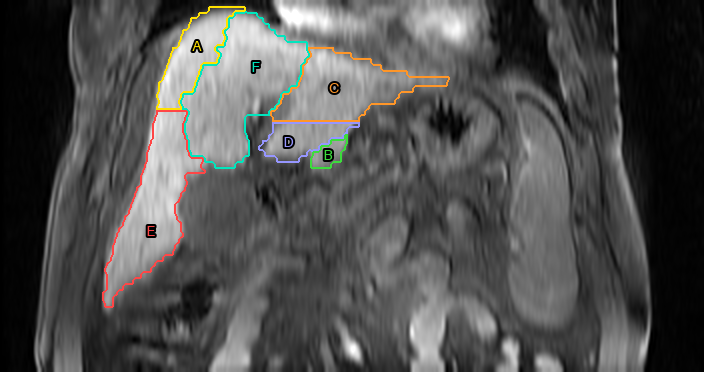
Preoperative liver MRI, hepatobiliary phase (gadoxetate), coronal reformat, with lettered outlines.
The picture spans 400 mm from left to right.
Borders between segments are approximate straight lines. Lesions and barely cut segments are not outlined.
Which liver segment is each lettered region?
A: segment 8
B: segment 1
C: segment 2
D: segment 3
E: segment 5
F: segment 4